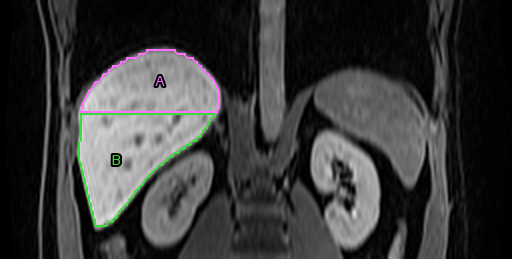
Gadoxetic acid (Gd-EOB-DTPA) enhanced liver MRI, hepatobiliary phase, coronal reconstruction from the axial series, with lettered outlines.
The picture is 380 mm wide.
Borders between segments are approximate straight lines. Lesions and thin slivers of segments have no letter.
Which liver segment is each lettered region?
A: segment VII
B: segment VI